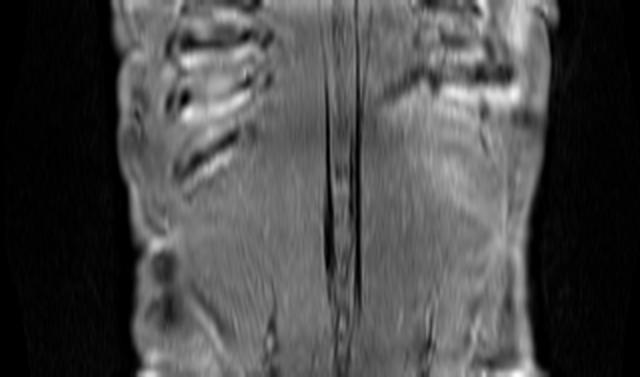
Hepatobiliary-phase MRI of the liver with Gd-EOB-DTPA, coronal reformat.
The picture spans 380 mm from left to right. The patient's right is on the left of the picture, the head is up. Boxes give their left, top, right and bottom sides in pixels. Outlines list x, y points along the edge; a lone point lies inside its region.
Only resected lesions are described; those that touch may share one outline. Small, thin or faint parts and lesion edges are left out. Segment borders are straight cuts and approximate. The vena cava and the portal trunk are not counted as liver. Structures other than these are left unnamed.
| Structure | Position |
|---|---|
| liver | (209, 96) |